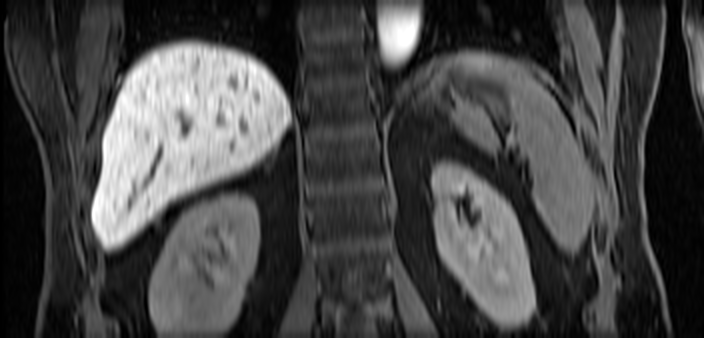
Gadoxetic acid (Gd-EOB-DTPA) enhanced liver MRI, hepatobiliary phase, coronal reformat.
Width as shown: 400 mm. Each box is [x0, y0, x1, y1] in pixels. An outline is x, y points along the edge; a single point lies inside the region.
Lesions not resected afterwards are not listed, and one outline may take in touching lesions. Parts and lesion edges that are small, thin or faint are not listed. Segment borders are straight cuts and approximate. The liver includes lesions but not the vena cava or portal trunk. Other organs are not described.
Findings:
- Liver: outline 189,37 224,42 235,53 258,58 265,64 265,72 269,70 275,83 281,85 291,120 279,146 267,157 234,179 222,179 195,194 181,194 119,252 106,252 90,225 90,207 102,172 104,133 120,85 126,70 147,53 154,53 159,42 186,42
- Spleen: outline 459,106 478,106 485,112 489,128 488,142 475,142 470,133 464,130 464,122 454,120 454,117 460,114 and outline 473,58 510,63 541,85 565,117 589,191 589,209 574,247 563,247 546,225 538,204 534,159 522,146 518,117 512,114 502,80 492,73 479,73 472,67
This slice passes through no resected lesion.